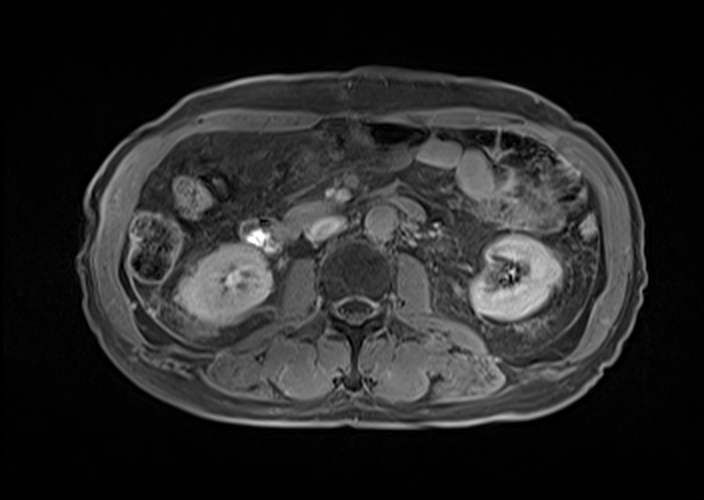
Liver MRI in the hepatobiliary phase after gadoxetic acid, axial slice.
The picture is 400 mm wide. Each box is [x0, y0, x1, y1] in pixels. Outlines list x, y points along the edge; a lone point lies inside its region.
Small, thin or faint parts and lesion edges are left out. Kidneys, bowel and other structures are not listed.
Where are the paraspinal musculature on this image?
The right paraspinal musculature lies at outline 326,342 343,348 349,371 321,399 290,399 279,387 259,399 250,399 232,395 216,387 210,379 210,372 216,366 230,360 245,360 288,344 315,352. The left paraspinal musculature lies at outline 380,342 400,346 429,342 447,348 452,356 489,362 501,372 503,385 485,397 438,403 434,399 438,380 432,377 427,395 407,403 388,403 376,397 376,388 364,371 368,350.